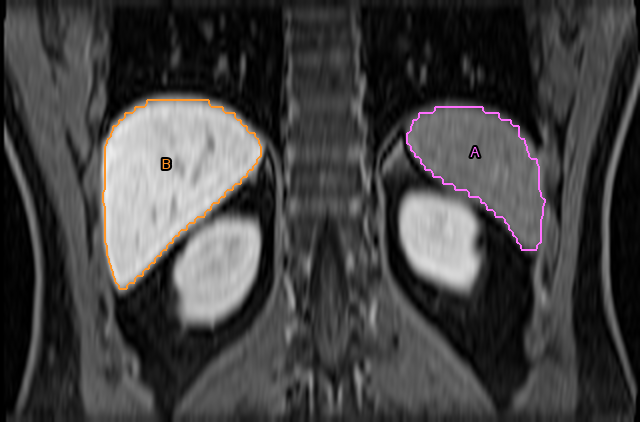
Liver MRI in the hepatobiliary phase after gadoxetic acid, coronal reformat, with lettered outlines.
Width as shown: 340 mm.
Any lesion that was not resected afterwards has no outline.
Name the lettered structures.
A: spleen
B: liver